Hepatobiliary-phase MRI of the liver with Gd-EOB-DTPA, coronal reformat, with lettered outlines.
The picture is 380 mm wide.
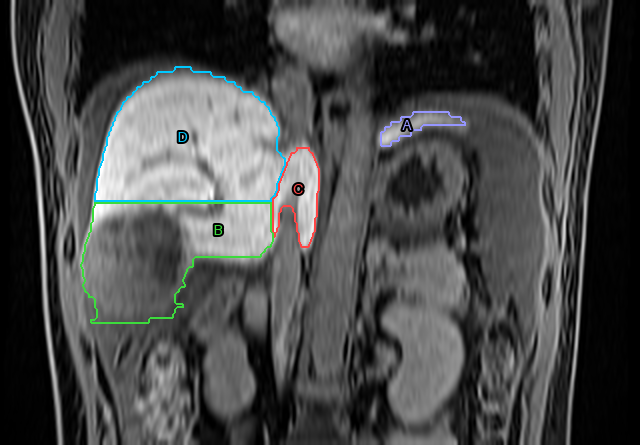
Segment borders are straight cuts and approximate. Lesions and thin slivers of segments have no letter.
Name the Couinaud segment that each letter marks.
A: Couinaud segment II
B: Couinaud segment V
C: Couinaud segment I
D: Couinaud segment VIII